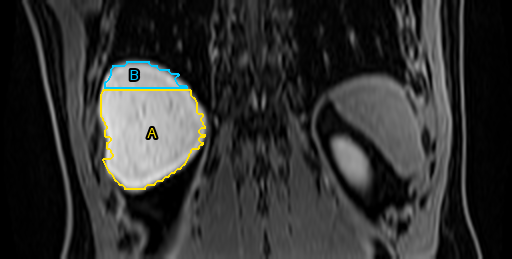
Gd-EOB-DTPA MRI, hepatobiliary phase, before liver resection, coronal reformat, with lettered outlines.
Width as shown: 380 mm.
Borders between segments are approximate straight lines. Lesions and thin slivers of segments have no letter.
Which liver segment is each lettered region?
A: segment VI (right posterior section, inferior)
B: segment VII (right posterior section, superior)